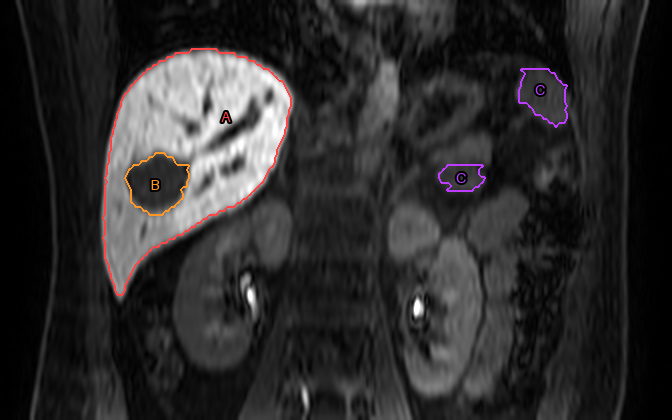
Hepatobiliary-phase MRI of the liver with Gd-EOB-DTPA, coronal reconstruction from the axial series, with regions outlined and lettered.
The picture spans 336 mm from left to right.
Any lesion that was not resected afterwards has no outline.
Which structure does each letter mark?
A: liver
B: hepatic lesion (later resected)
C: spleen